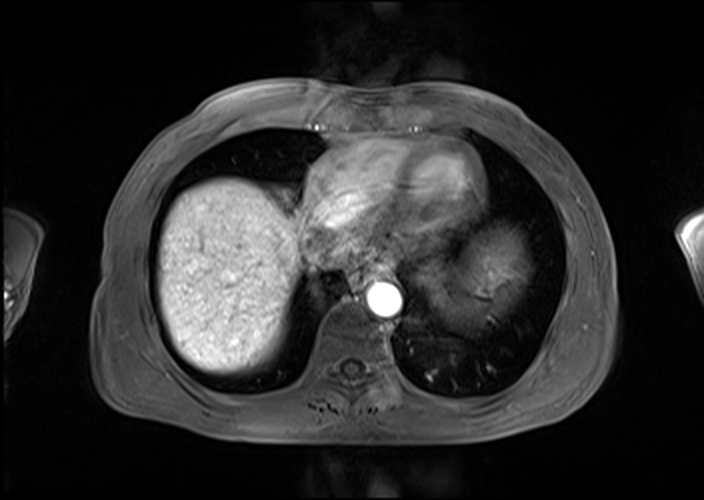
Liver MRI in the hepatobiliary phase after gadoxetic acid, axial image.
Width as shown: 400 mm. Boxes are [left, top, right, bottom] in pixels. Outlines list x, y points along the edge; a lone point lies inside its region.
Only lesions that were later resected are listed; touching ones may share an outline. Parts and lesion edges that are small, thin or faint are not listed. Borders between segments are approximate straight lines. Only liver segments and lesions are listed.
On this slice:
- S4: (249, 197)
- S7: (236, 328)
- S8: (211, 245)